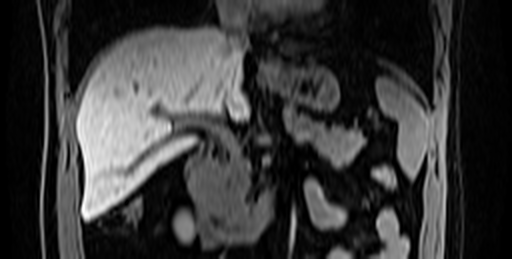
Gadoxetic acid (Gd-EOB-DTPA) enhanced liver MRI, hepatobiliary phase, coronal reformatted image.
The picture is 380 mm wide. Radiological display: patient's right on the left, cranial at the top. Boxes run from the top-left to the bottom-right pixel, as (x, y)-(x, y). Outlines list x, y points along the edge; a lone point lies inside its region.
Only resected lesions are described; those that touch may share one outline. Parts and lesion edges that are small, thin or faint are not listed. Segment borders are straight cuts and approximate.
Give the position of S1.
Outline (236, 49) (241, 49) (243, 53) (241, 91) (249, 106) (249, 116) (245, 120) (234, 120) (226, 112) (214, 112).
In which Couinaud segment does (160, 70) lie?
S8.
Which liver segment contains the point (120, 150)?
S5.
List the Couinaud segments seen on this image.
S1, S4, S5 and S8.
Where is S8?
Outline (143, 28) (214, 28) (216, 32) (221, 33) (225, 41) (225, 71) (223, 87) (213, 108) (205, 108) (203, 112) (80, 112) (82, 98) (94, 69) (100, 63) (100, 57) (117, 40) (123, 40) (131, 32) (141, 32).